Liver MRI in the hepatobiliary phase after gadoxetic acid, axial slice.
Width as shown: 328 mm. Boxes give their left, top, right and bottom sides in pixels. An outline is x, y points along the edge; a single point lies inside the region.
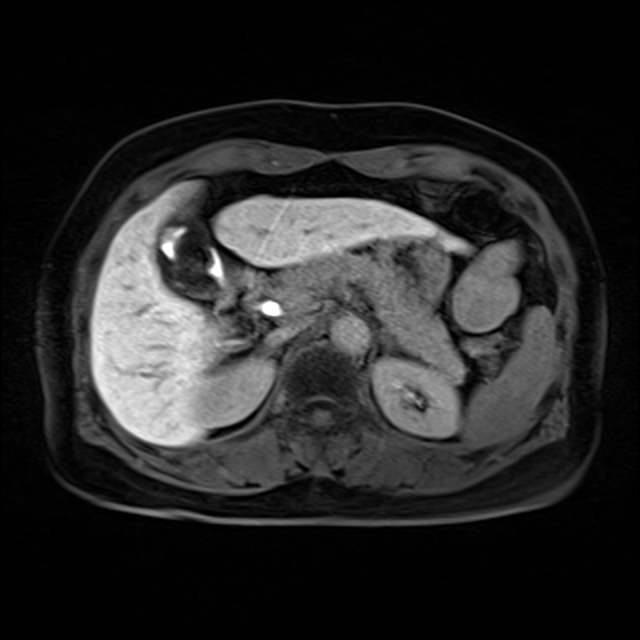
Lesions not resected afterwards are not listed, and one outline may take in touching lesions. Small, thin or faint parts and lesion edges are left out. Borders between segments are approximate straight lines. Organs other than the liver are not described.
Couinaud segment III occupies outline (252, 194) (310, 198) (373, 196) (433, 218) (477, 249) (467, 255) (452, 255) (425, 241) (372, 241) (334, 251) (299, 267) (258, 267) (224, 249) (210, 227) (212, 214). Couinaud segment IV lies at outline (204, 178) (205, 183) (201, 189) (163, 222) (157, 235) (137, 217) (132, 217) (134, 210) (143, 206) (148, 200) (163, 194) (172, 186) (188, 180) (203, 180). Couinaud segment V occupies outline (130, 218) (137, 218) (157, 236) (157, 261) (169, 287) (194, 306) (205, 308) (219, 322) (221, 335) (215, 341) (90, 355) (90, 320) (98, 280) (114, 234). Couinaud segment VI occupies outline (204, 342) (215, 342) (215, 353) (191, 394) (191, 421) (205, 430) (205, 435) (195, 443) (156, 445) (132, 435) (104, 403) (90, 373) (90, 356) (94, 354).
This slice passes through no resected lesion.